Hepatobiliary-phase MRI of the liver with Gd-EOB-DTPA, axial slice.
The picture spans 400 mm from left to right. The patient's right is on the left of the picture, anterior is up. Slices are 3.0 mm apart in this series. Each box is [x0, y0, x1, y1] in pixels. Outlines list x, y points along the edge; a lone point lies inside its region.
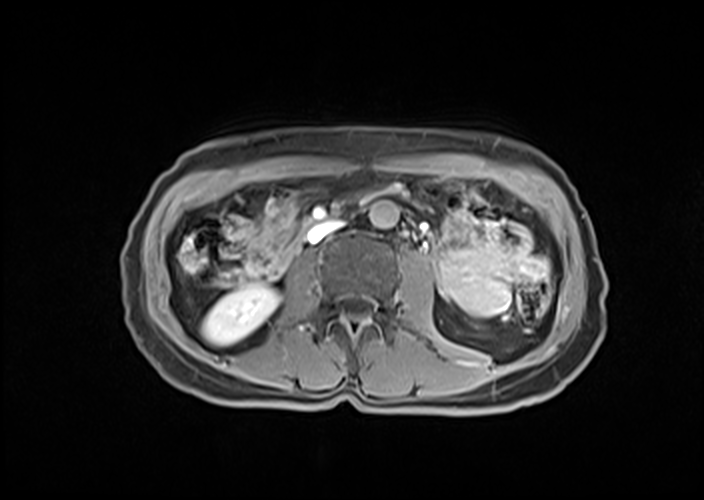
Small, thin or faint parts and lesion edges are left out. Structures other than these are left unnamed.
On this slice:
- Right paraspinal muscle group (erector spinae): outline 296,334 309,334 314,348 323,348 326,342 335,344 345,370 339,385 308,389 294,379 289,387 282,387 254,381 234,369 240,356 277,350
- Left paraspinal muscle group (erector spinae): outline 398,338 415,342 438,360 473,360 485,364 489,371 479,383 451,393 424,393 421,387 407,397 366,393 362,381 364,350 383,344 391,352